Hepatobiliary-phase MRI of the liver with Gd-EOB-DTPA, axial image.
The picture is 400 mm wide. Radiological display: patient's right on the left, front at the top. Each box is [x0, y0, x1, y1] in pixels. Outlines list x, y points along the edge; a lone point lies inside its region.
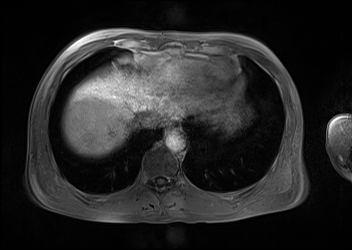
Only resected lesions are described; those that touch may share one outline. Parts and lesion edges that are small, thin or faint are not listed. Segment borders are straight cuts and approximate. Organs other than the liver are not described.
{"segment IV": "outline 129,78 132,78 133,79 138,80 146,89 146,90 149,94 149,96 150,97 150,101 146,106 145,106 144,103 142,101 140,96 138,94 135,87 133,85 131,80", "segment VII": "outline 76,86 79,86 110,103 135,114 135,116 129,121 129,131 125,139 113,149 98,154 85,154 68,142 62,131 61,125 64,107", "segment VIII": "outline 98,72 111,72 123,78 129,79 145,108 136,112 130,112 79,85 82,80", "focal liver lesion": "[61, 97, 122, 152]; located in segment VII; longest diameter 70 mm here; hypointense to the surrounding liver"}